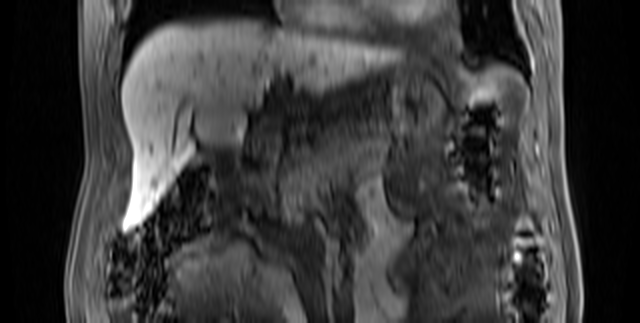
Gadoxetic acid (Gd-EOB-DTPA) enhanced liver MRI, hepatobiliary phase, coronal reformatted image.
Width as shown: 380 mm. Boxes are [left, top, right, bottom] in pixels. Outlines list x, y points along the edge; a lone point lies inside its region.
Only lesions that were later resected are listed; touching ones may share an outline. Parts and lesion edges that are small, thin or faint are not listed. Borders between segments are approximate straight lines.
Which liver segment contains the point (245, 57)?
Segment IV (left medial section).
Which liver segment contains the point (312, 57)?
Segment II (left lateral section, superior).
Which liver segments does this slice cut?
Segments II, III, IV, V and VIII.
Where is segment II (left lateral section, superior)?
Outline 291,30 296,30 299,35 338,35 340,40 364,40 366,45 374,45 376,50 400,50 401,54 394,65 380,65 378,70 366,70 364,75 353,75 350,80 295,80 290,74.